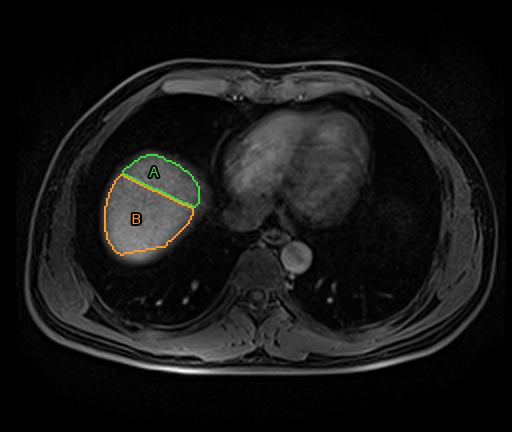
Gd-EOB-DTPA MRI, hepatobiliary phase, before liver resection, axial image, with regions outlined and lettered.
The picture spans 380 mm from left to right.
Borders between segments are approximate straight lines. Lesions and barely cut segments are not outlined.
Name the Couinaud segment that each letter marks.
A: segment 4
B: segment 8